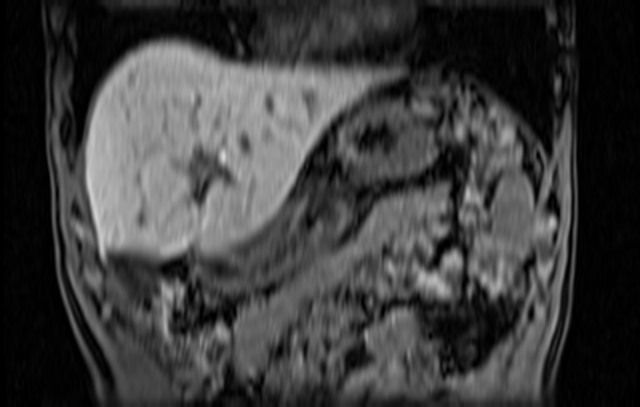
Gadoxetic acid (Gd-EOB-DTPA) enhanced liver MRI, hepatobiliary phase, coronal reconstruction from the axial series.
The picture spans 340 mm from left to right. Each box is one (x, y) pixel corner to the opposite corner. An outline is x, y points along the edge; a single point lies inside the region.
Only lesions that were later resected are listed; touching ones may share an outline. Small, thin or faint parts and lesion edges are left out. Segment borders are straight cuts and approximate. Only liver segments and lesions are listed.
{"S2": "outline 242,68 388,68 399,77 394,84 375,84 373,89 365,89 356,101 341,106 311,142 310,152 229,152 238,117 238,103 232,91 240,83", "S3": "outline 230,153 305,153 305,156 293,176 293,185 271,219 265,219 256,231 241,236 238,242 229,242 226,248 205,248 200,233 202,210 210,190 208,182 220,159 228,158", "S4": "outline 153,40 184,40 241,68 231,91 237,117 229,156 221,157 216,169 189,171 201,230 176,253 104,247 126,190 122,159 130,151 136,100 132,52", "S5": "outline 121,169 125,171 125,190 113,210 105,233 103,247 107,258 101,259 98,250 102,244 92,213 86,170", "S8": "outline 124,57 131,57 135,74 129,151 121,159 120,169 85,169 84,142 90,134 94,108 104,80"}